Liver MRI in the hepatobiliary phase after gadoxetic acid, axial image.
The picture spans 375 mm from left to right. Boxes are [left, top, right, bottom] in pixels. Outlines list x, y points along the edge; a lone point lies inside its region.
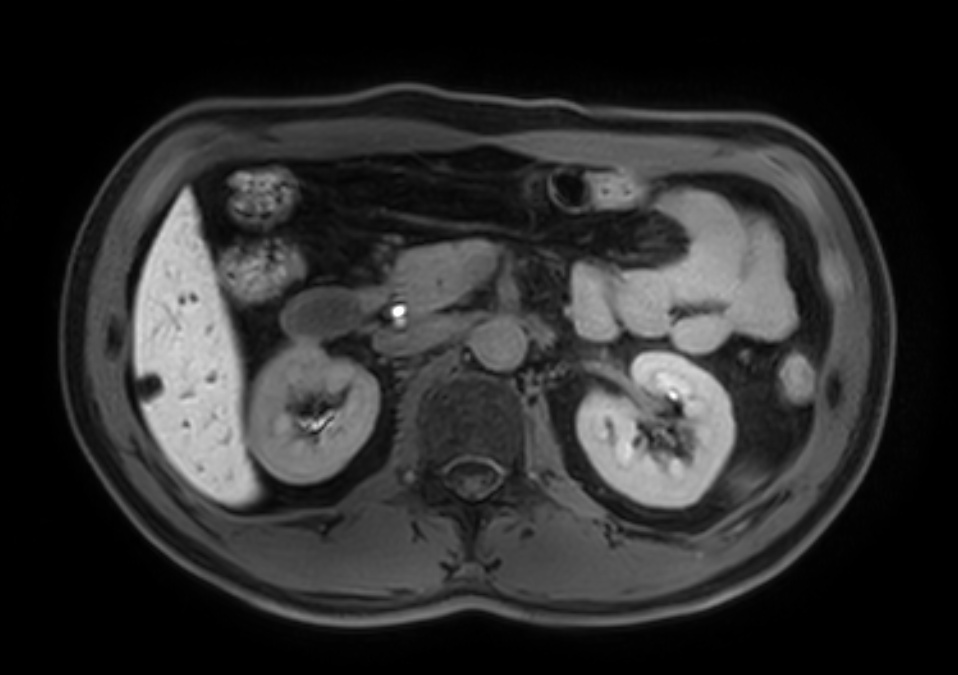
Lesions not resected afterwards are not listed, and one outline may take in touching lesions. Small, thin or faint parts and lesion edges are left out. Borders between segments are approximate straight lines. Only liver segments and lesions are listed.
Findings:
- S5: [135, 193, 239, 396]
- S6: [138, 392, 255, 503]
This slice passes through no resected lesion.